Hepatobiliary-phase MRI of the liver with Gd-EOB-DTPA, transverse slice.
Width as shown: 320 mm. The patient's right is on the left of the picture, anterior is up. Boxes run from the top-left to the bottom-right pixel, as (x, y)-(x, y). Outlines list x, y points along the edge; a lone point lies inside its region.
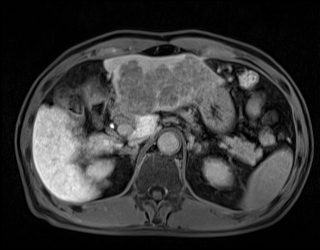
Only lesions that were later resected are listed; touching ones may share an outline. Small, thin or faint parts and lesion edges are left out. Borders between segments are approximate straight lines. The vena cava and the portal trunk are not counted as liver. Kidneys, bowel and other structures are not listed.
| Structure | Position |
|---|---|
| liver | (31, 105)-(114, 202) and (104, 54)-(223, 140) |
| spleen | outline (280, 149) (288, 151) (291, 156) (289, 170) (282, 185) (268, 200) (252, 207) (243, 207) (241, 203) (247, 194) (248, 183) (250, 182) (252, 174) (271, 155) |
| right back muscle group (paraspinal) | (78, 197)-(153, 225) |
| left back muscle group (paraspinal) | (158, 200)-(236, 228) |
| lesion | (115, 54)-(218, 113); in segment III; 103 mm across on this slice; hypointense relative to the liver |